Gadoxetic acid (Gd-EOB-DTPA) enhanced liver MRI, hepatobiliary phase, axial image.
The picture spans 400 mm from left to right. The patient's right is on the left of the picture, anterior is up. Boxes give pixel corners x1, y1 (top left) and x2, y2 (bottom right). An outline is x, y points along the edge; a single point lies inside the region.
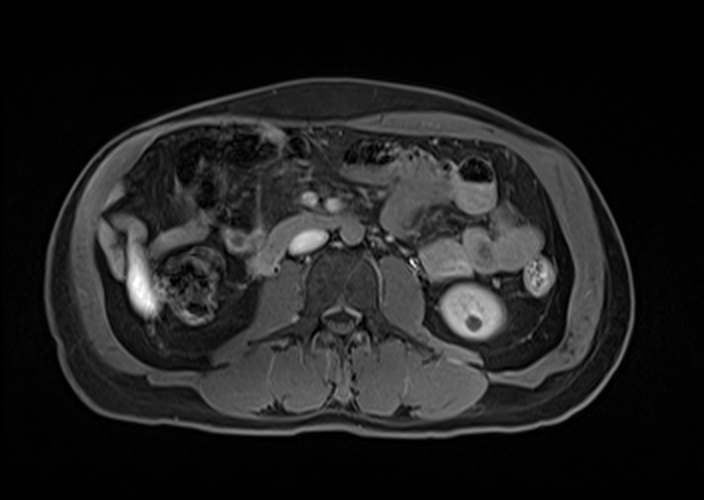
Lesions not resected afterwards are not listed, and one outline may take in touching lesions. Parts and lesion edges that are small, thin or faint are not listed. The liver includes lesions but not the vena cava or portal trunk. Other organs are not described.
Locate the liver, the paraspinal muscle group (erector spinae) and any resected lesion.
The liver is seen at outline 132,242 149,276 149,287 155,294 155,301 157,302 155,315 142,315 134,309 130,301 130,294 128,293 128,244. The right paraspinal muscle group (erector spinae) lies at outline 250,350 271,350 274,354 292,350 329,352 337,372 337,387 319,407 301,415 288,411 283,403 266,407 259,412 261,417 224,415 206,403 202,384 212,372 245,362. The left paraspinal muscle group (erector spinae) lies at outline 388,346 408,356 431,354 440,364 479,370 485,391 451,419 422,419 419,409 405,403 391,415 366,413 352,391 350,366 360,348.